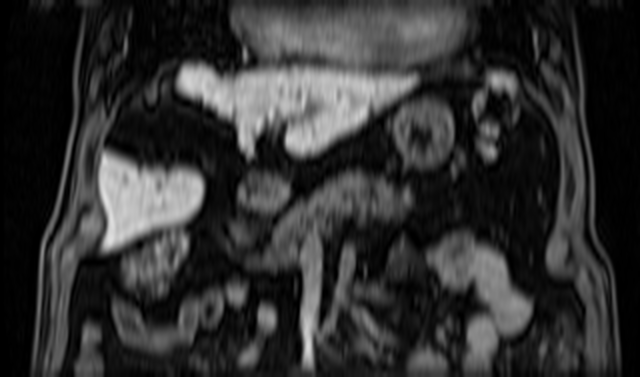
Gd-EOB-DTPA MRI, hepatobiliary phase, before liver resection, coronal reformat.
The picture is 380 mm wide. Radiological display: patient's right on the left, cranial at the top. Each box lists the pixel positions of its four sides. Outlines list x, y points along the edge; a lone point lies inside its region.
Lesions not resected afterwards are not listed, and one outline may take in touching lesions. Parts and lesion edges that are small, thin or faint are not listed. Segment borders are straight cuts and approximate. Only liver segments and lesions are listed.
S2 lies at (326, 94). S3 is seen at (302, 141). S4 lies at (170, 194) and (250, 99). S5: (121, 218).
No resected lesion lies on this slice.